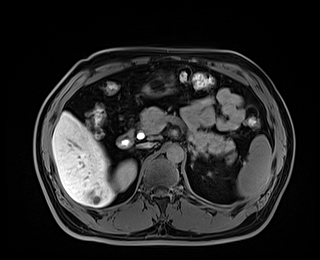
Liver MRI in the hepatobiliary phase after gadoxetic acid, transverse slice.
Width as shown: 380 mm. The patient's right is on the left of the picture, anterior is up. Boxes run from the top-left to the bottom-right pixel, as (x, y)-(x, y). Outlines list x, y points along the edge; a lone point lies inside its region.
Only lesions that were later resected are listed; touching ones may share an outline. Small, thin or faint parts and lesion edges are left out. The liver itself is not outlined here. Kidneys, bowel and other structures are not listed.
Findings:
- Spleen: outline (258, 137) (264, 138) (269, 146) (269, 165) (267, 174) (262, 185) (252, 195) (244, 195) (239, 190) (239, 174) (249, 162) (251, 144) (254, 139)
- Right back muscle group (paraspinal): outline (138, 201) (143, 203) (143, 212) (145, 209) (148, 209) (148, 204) (157, 207) (159, 215) (155, 219) (151, 218) (152, 223) (148, 227) (131, 231) (114, 231) (101, 226) (97, 221) (105, 216) (107, 222) (112, 216) (129, 208)
- Left back muscle group (paraspinal): outline (182, 200) (185, 200) (190, 204) (198, 207) (213, 217) (217, 214) (220, 214) (230, 217) (230, 220) (221, 226) (209, 228) (184, 228) (176, 225) (173, 223) (173, 219) (169, 217) (167, 208) (170, 204) (175, 204) (179, 210)
- Focal liver lesion: outline (93, 188) (94, 188) (95, 194) (97, 196) (100, 196) (101, 197) (101, 200) (99, 202) (98, 204) (88, 203) (87, 193) (89, 191) (89, 190) (90, 190); longest diameter 21 mm here